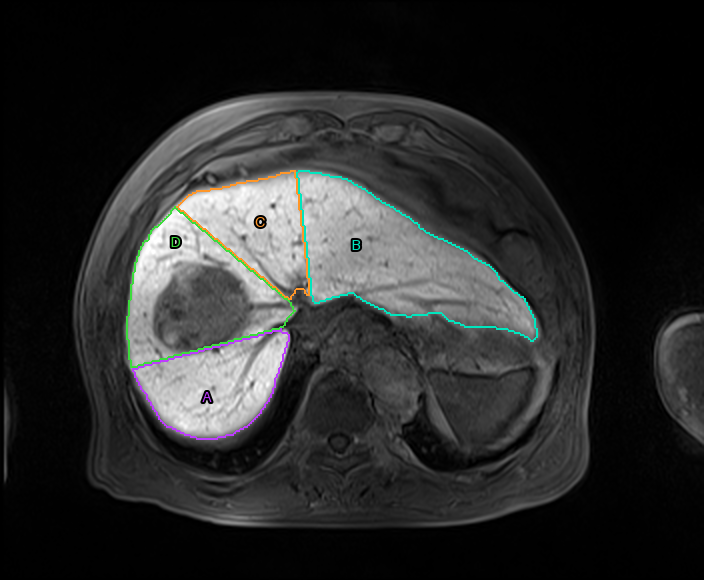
Gadoxetic acid (Gd-EOB-DTPA) enhanced liver MRI, hepatobiliary phase, axial slice, with lettered outlines.
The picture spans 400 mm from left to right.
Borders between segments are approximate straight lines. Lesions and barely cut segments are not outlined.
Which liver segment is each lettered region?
A: segment VII
B: segment II
C: segment IV
D: segment VIII